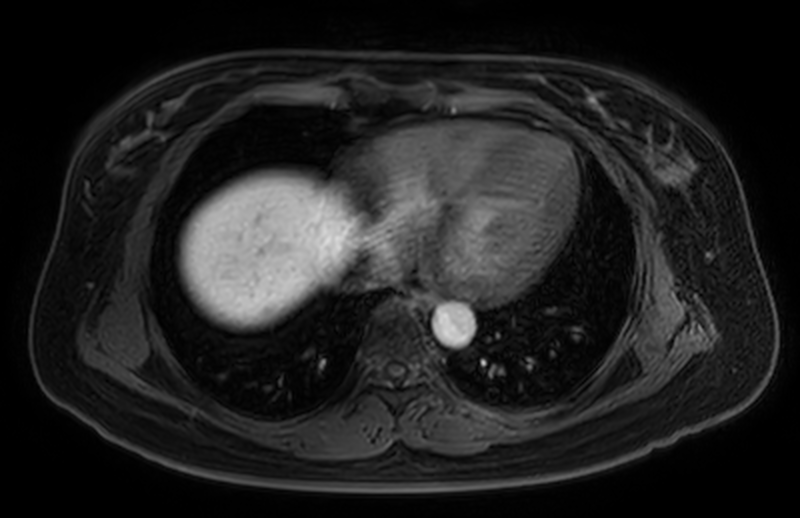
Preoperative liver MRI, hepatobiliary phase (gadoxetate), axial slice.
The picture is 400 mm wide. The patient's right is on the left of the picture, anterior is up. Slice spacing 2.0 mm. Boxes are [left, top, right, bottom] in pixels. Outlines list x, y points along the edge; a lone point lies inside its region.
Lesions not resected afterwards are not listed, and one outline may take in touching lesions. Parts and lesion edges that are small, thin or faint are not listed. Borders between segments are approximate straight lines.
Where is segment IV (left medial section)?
Outline 272,174 303,178 339,200 349,220 349,235 337,259 216,199 248,178.
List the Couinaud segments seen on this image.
Segments IV, VII and VIII.
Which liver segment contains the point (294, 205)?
Segment IV (left medial section).
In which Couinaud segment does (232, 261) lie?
Segment VIII (right anterior section, superior).